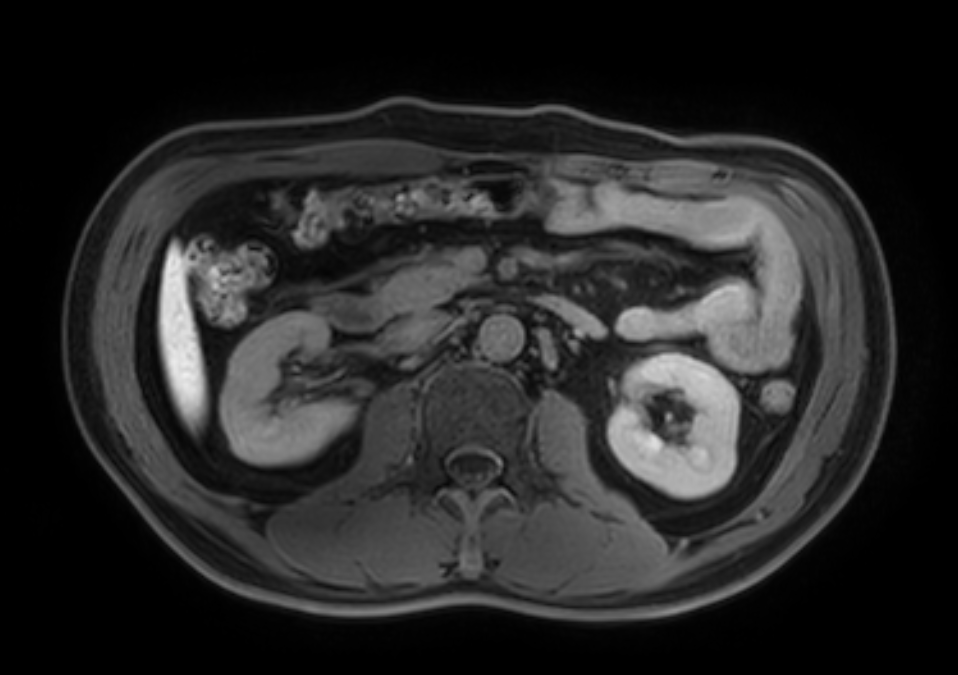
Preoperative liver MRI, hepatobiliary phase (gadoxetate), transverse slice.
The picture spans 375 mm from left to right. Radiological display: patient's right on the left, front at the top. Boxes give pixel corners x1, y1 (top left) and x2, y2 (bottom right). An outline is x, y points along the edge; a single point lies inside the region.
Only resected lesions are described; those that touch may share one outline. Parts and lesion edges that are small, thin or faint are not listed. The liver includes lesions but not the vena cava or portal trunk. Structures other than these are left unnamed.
The liver is seen at x1=161 y1=252 x2=202 y2=418. The right back muscle group (paraspinal) lies at x1=267 y1=489 x2=458 y2=586. The left back muscle group (paraspinal) occupies x1=486 y1=499 x2=669 y2=596.